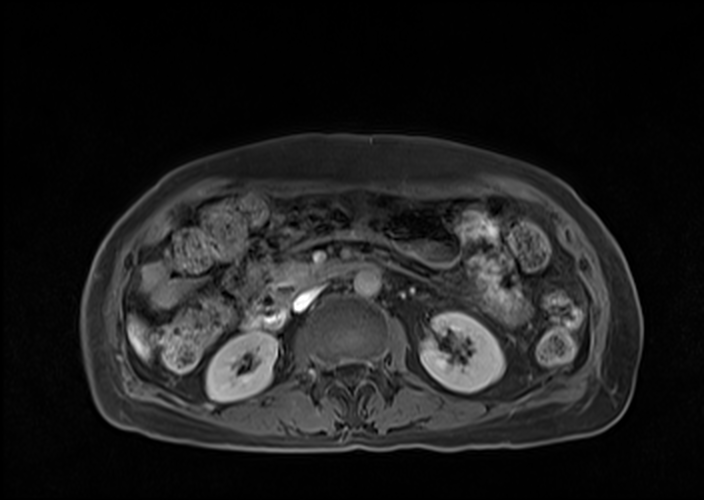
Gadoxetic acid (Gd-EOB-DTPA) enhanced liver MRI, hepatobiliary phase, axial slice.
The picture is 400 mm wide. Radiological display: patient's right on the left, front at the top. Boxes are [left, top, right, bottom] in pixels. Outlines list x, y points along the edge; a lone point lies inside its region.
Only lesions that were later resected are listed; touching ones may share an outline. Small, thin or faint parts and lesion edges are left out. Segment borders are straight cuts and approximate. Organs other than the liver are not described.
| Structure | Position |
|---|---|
| Couinaud segment VI | outline 128,332 143,332 143,339 149,346 149,361 142,361 142,358 138,357 128,339 |
No lesion that was later resected is cut by this slice.